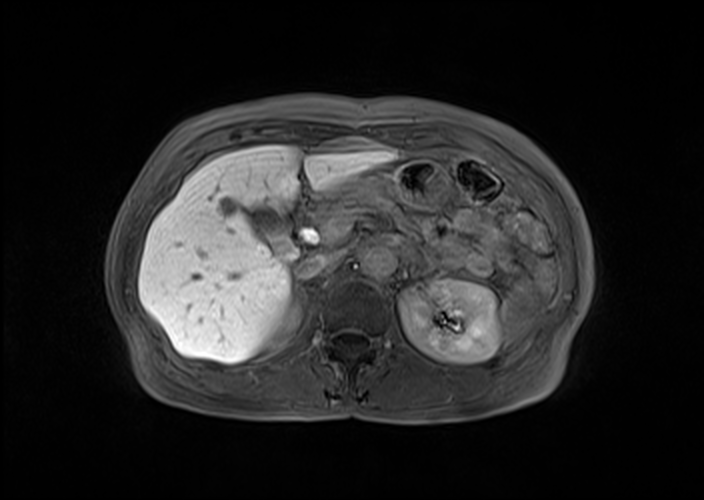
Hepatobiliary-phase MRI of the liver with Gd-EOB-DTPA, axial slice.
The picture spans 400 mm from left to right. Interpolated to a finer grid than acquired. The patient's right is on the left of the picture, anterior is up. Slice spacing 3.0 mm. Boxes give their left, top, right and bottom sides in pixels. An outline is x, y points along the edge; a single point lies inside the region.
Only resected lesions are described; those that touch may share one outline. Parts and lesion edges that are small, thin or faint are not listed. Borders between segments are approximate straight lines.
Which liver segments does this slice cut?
Segments III, IV, V and VI.
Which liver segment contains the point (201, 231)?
Segment V.
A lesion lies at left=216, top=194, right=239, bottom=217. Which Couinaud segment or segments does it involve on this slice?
Segment V.
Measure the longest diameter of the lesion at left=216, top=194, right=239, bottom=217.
About 14 mm.
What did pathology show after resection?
Hepatic metastasis.